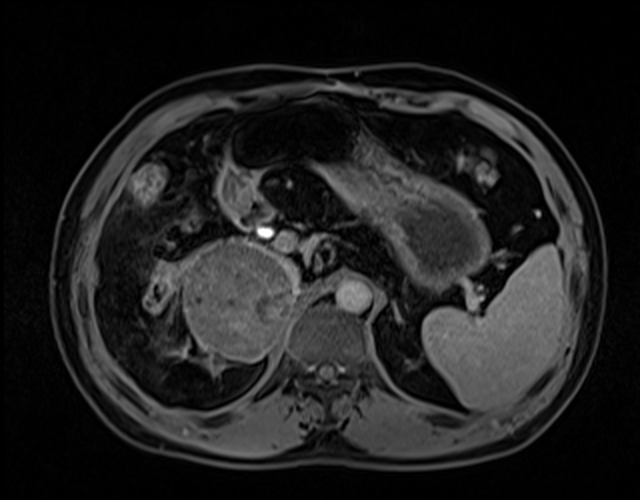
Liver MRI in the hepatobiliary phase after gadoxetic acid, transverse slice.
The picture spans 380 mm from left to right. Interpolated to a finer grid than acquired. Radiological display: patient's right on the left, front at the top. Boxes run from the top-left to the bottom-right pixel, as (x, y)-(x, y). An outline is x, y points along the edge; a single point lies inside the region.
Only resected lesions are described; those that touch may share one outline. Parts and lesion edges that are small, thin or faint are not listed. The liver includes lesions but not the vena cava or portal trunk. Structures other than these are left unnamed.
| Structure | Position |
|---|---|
| spleen | outline (546, 248) (555, 250) (561, 270) (561, 307) (551, 353) (521, 395) (497, 405) (472, 405) (462, 399) (450, 376) (424, 351) (424, 326) (438, 312) (459, 312) (470, 324) (483, 320) (490, 304) (504, 293) (516, 272) (538, 250) |
| hepatic lesion | outline (224, 240) (241, 240) (254, 248) (263, 248) (279, 262) (295, 284) (295, 305) (279, 341) (255, 361) (226, 357) (217, 349) (206, 349) (184, 315) (184, 272) (190, 260) (198, 252); measuring 74 mm on this slice |